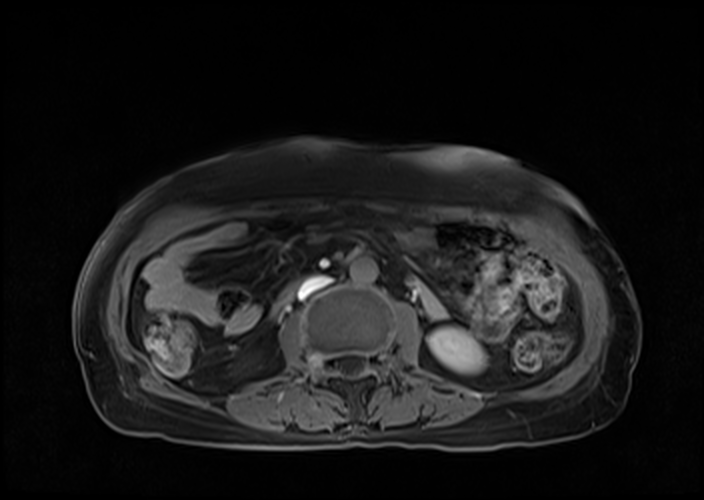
Liver MRI in the hepatobiliary phase after gadoxetic acid, axial slice.
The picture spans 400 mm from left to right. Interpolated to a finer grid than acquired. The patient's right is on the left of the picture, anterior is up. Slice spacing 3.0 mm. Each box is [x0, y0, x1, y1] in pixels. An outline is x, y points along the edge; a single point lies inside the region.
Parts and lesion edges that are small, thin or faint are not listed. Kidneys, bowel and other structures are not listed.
The right paraspinal musculature occupies [230, 388, 343, 429]. Left paraspinal musculature: [368, 378, 473, 425].